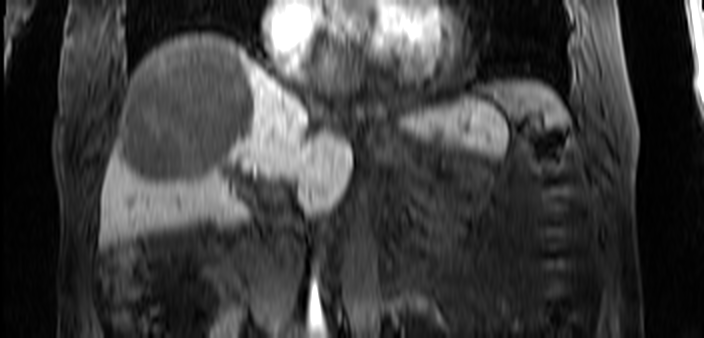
Gd-EOB-DTPA MRI, hepatobiliary phase, before liver resection, coronal reformat.
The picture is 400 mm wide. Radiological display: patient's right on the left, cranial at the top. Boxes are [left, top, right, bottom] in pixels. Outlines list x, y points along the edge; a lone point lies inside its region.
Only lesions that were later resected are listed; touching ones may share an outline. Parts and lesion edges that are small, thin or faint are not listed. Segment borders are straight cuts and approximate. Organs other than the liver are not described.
Segment I occupies outline 321,132 338,132 344,137 353,154 353,162 341,199 331,215 305,216 298,204 296,180 292,175 306,148. Segment II is seen at outline 457,100 488,100 503,117 507,146 445,147 443,142 417,142 414,133 402,125 405,116 414,116 429,106 454,106. Segment V: outline 108,169 285,172 267,173 264,179 260,173 239,173 236,179 227,180 247,212 232,226 221,226 218,221 165,226 148,237 111,242 105,252 98,252. Segment VIII: outline 175,32 222,32 225,37 234,37 243,43 253,61 261,64 265,77 275,88 297,101 305,112 307,125 305,151 295,159 295,168 108,168 134,70 155,42 164,42. The liver lesion is seen at outline 189,42 230,42 231,51 247,64 255,107 249,135 233,143 230,163 221,163 194,184 143,184 128,172 120,157 120,122 130,80 151,53 182,53, lying in segment VIII, 94 mm across on this slice, hypointense relative to the liver.